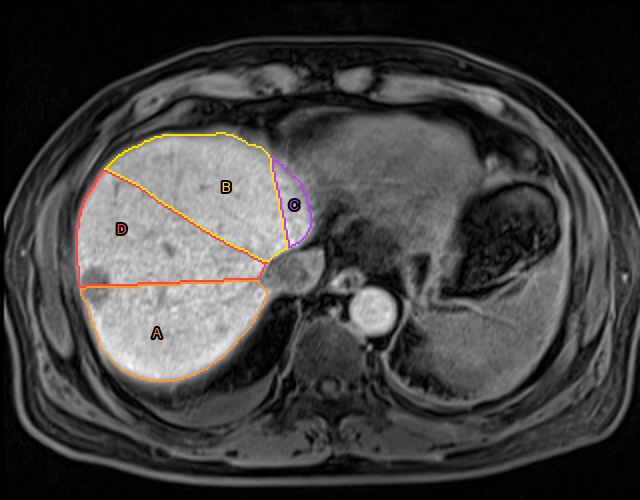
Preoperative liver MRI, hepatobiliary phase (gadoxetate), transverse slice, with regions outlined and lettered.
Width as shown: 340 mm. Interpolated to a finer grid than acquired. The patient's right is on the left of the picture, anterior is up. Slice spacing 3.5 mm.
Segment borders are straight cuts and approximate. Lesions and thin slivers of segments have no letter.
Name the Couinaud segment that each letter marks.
A: segment VII (right posterior section, superior)
B: segment IV (left medial section)
C: segment II (left lateral section, superior)
D: segment VIII (right anterior section, superior)